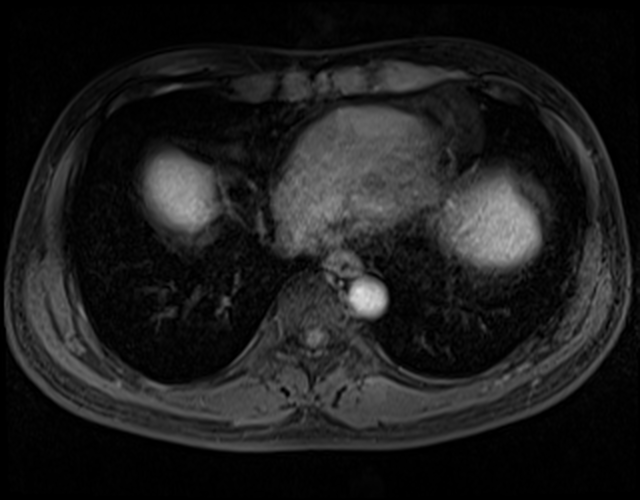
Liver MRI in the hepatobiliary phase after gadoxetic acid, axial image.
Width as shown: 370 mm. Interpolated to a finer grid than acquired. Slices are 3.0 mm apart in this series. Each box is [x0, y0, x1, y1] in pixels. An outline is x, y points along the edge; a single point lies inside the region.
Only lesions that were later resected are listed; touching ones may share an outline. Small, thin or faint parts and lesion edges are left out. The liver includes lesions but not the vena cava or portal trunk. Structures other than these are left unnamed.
{"liver": "outline 170,154 199,164 213,176 215,207 207,214 207,219 193,229 164,219 146,191 148,168 154,160 and outline 492,178 507,180 533,212 539,230 537,247 521,263 482,263 460,249 448,233 446,220 452,206 468,190"}